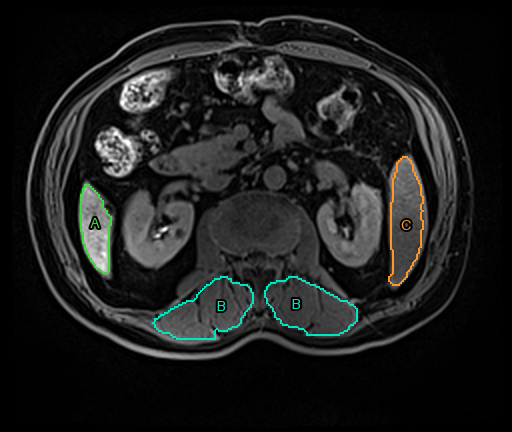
Gadoxetic acid (Gd-EOB-DTPA) enhanced liver MRI, hepatobiliary phase, transverse slice, with lettered outlines.
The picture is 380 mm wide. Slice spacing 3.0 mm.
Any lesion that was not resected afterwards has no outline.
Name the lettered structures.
A: liver
B: back muscle group (paraspinal)
C: spleen